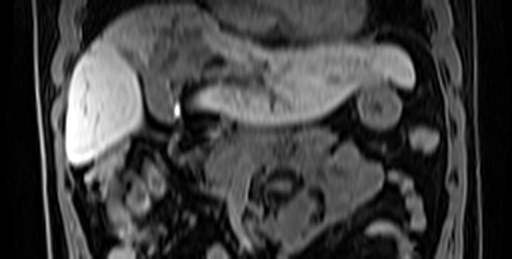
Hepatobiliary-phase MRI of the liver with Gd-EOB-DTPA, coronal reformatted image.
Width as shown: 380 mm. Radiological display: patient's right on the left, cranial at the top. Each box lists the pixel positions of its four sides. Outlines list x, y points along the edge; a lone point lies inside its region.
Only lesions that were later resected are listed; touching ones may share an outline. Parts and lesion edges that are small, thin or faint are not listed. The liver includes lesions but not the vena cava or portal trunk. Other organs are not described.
The liver lies at outline (139, 4) (188, 4) (214, 16) (220, 32) (236, 32) (261, 49) (395, 45) (411, 57) (415, 87) (363, 76) (365, 83) (321, 120) (248, 124) (224, 120) (190, 95) (209, 85) (240, 85) (229, 68) (200, 68) (196, 80) (151, 80) (142, 57) (124, 48) (147, 120) (86, 165) (73, 165) (64, 130) (74, 65) (111, 20). The lesion lies at left=148, top=28, right=211, bottom=80, 51 mm across on this slice.